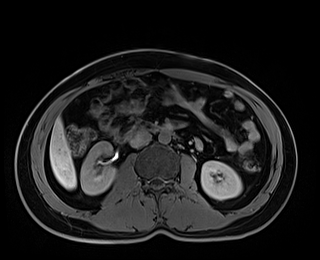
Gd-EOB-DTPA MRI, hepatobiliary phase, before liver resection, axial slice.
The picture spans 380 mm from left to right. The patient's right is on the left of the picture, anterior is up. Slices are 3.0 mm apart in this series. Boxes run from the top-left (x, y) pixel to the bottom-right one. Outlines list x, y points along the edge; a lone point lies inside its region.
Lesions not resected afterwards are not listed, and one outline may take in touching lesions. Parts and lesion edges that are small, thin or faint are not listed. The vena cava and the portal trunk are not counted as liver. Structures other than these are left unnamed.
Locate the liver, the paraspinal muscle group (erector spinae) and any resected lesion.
The liver is seen at outline 58,118 60,119 62,125 63,136 75,175 75,185 71,188 65,187 59,181 53,170 50,158 51,135. The right paraspinal muscle group (erector spinae) occupies outline 135,198 148,198 152,201 155,207 154,217 152,219 154,221 154,225 152,227 147,229 135,228 133,230 118,230 102,227 91,220 104,210 117,204 119,201. The left paraspinal muscle group (erector spinae) lies at outline 165,197 180,199 187,197 195,204 223,215 226,222 221,226 205,229 189,231 188,229 191,226 189,225 185,229 179,230 175,226 170,226 167,223 168,219 160,205.
This slice passes through no resected lesion.